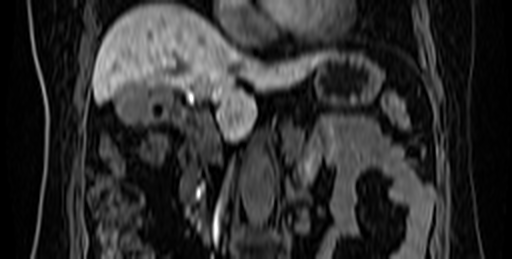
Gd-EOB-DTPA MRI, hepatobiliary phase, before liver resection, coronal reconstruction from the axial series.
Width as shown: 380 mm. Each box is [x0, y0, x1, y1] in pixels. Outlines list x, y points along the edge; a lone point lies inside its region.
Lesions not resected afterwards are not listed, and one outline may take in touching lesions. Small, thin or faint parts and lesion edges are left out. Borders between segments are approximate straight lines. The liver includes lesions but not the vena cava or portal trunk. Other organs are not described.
The liver is seen at outline 148,0 169,0 188,8 206,20 245,61 255,61 265,69 310,53 333,55 314,64 300,80 278,88 255,88 248,80 241,80 255,102 255,120 244,137 225,137 210,94 188,84 123,84 106,100 97,100 92,78 106,33 131,8.